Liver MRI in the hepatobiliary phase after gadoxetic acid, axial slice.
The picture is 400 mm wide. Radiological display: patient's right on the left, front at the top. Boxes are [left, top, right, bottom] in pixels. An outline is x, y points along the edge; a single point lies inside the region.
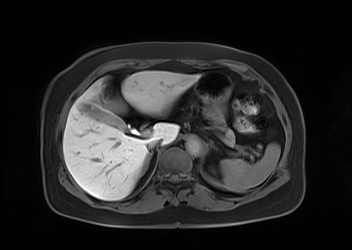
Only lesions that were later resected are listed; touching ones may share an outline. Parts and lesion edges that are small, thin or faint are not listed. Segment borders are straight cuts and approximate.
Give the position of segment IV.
Outline 98,80 101,80 101,89 97,98 82,104 76,102 77,100.
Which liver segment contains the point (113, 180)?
Segment VI.
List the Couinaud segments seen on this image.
Segments I, III, IV, V and VI.